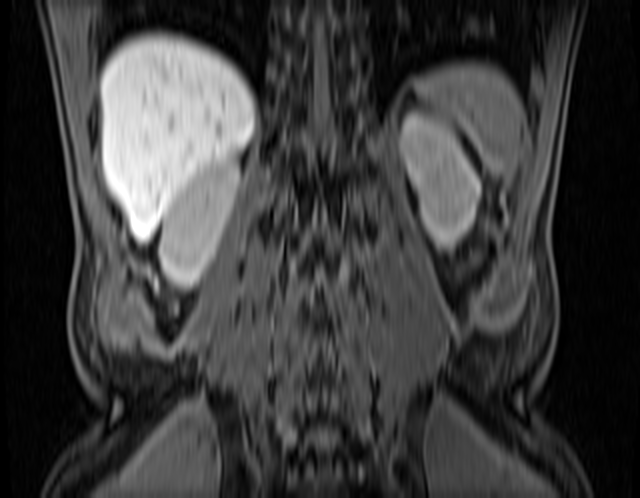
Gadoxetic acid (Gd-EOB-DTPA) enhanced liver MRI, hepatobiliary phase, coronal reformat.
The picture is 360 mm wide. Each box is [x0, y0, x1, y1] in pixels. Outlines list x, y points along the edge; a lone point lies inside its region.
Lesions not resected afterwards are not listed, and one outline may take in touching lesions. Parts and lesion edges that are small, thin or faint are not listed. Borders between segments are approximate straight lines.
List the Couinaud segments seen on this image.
Couinaud segments VI and VII.
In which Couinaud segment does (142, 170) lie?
Couinaud segment VI.